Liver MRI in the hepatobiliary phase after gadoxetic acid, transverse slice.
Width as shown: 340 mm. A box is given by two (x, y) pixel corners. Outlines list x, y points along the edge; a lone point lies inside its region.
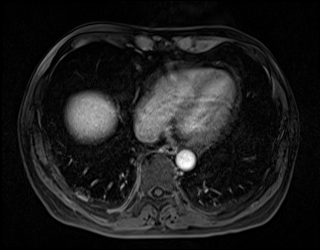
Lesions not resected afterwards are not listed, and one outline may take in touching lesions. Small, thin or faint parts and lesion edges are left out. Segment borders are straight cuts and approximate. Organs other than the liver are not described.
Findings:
- Segment IV: outline (90, 90) (97, 90) (107, 95) (112, 102) (115, 113) (107, 108) (103, 104) (92, 99) (83, 93) (84, 92)
- Segment VIII: outline (82, 93) (115, 114) (113, 124) (108, 130) (99, 133) (80, 134) (71, 126) (68, 116) (68, 105) (73, 98)